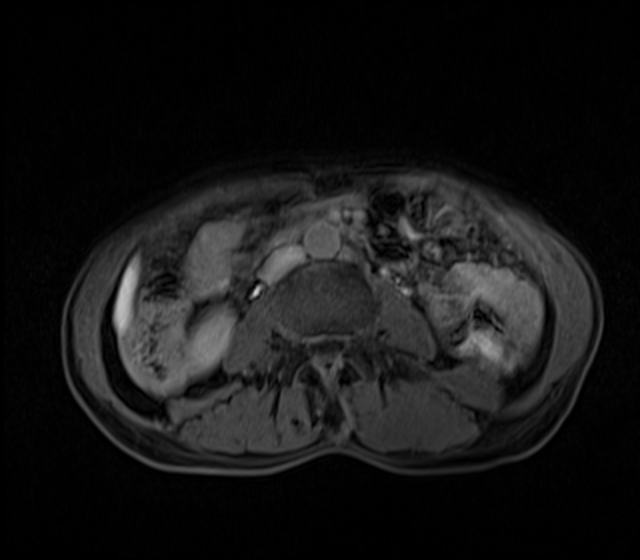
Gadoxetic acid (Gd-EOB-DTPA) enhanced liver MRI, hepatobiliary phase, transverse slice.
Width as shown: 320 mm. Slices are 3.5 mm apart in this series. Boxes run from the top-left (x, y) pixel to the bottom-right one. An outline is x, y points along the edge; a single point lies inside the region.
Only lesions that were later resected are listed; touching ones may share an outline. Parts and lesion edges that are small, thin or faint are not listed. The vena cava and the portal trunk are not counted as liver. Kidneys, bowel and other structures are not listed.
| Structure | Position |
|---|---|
| liver | outline 136,252 141,252 141,259 139,260 139,269 137,270 137,283 135,284 133,297 131,298 133,300 131,304 131,315 129,316 129,323 125,326 123,333 120,335 114,329 114,304 120,297 118,294 120,293 122,278 128,269 128,264 132,256 |
| right paraspinal musculature | (180, 378) to (313, 451) |
| left paraspinal musculature | (352, 384) to (477, 449) |
No resected lesion lies on this slice.